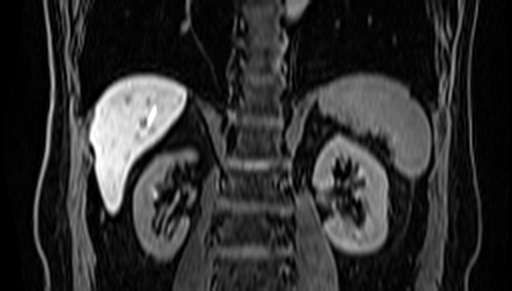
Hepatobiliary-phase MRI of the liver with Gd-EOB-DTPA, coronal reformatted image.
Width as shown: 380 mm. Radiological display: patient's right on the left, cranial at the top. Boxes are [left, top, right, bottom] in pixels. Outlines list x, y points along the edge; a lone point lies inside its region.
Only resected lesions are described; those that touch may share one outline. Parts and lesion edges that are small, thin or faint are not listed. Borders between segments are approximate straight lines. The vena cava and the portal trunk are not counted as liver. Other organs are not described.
{"liver": "outline 138,73 153,73 155,77 167,77 169,81 176,81 183,86 185,99 181,111 167,126 165,132 133,158 125,174 121,200 112,213 100,192 96,176 96,150 90,140 90,130 96,116 96,106 106,90 117,81 122,81 124,77 136,77", "spleen": "outline 342,77 389,77 402,85 417,102 427,118 425,124 429,126 429,152 420,177 407,177 402,172 396,164 394,142 386,132 380,128 360,128 338,112 324,111 320,103 322,90"}
No lesion that was later resected is cut by this slice.